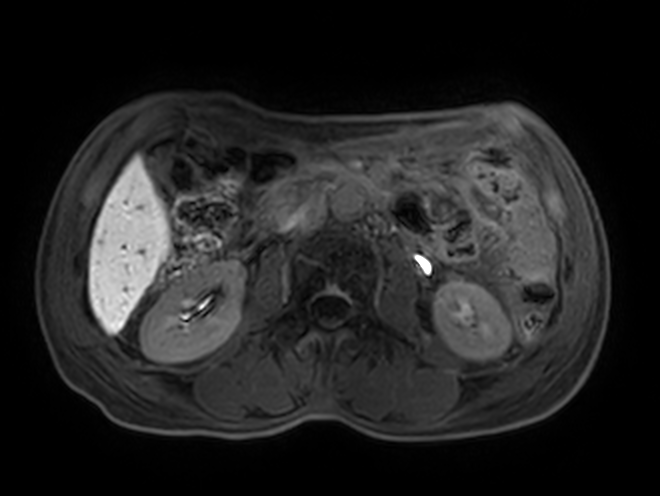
Hepatobiliary-phase MRI of the liver with Gd-EOB-DTPA, axial image.
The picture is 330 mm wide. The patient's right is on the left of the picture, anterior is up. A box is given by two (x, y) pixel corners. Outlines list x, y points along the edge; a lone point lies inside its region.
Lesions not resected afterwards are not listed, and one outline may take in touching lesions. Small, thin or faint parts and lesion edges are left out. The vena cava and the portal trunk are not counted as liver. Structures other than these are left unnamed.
The liver is seen at (90, 158)-(167, 331). The right paraspinal muscle group occupies (194, 350)-(313, 419). Left paraspinal muscle group: (340, 358)-(459, 419).
No resected lesion lies on this slice.